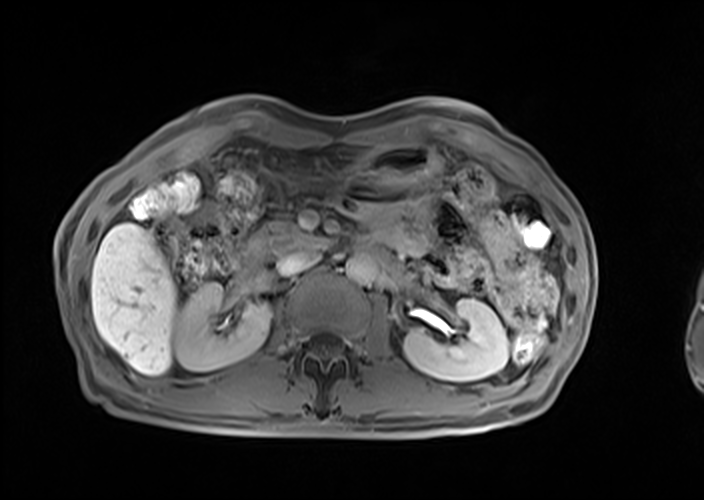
Liver MRI in the hepatobiliary phase after gadoxetic acid, transverse slice.
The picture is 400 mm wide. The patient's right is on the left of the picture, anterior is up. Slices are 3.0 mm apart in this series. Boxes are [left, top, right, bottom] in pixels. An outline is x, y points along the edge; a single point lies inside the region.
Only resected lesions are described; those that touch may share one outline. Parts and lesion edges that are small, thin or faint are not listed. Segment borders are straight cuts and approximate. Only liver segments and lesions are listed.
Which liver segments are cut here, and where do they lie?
Segment V lies at [92, 222, 169, 285]. Segment VI: [92, 282, 177, 375].